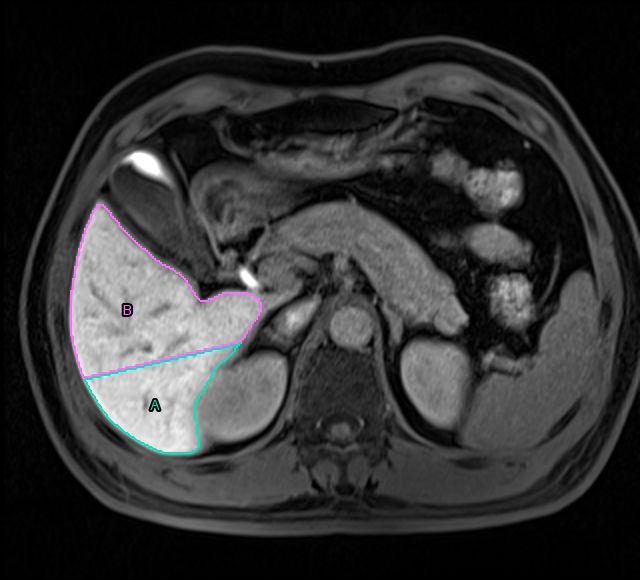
Gadoxetic acid (Gd-EOB-DTPA) enhanced liver MRI, hepatobiliary phase, axial image, with lettered outlines.
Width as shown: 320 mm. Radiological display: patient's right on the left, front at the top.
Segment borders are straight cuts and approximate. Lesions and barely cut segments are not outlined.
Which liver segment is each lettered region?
A: segment VI
B: segment V